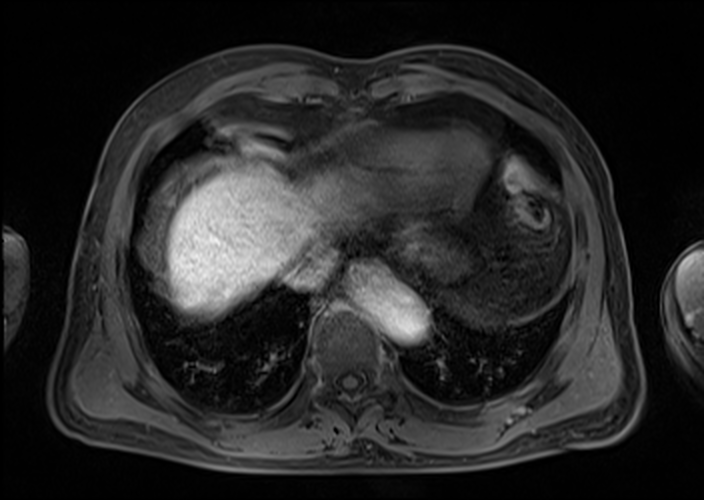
Liver MRI in the hepatobiliary phase after gadoxetic acid, transverse slice.
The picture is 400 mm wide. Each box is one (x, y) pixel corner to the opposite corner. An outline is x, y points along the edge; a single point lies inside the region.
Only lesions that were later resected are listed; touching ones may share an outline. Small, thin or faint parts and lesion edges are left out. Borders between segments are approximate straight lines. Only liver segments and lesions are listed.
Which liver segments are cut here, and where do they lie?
Couinaud segment II: outline 324,178 333,178 341,186 345,194 345,209 341,215 332,215 318,221. Couinaud segment IV is seen at outline 250,166 271,168 286,186 304,194 323,178 317,223 295,249 180,213 180,208 198,188 222,174. Couinaud segment VII lies at outline 240,292 243,293 234,297 225,307 217,311 190,309 180,305 184,302 229,296. Couinaud segment VIII lies at outline 178,212 293,251 267,279 247,291 180,303 170,281 168,261 170,232.